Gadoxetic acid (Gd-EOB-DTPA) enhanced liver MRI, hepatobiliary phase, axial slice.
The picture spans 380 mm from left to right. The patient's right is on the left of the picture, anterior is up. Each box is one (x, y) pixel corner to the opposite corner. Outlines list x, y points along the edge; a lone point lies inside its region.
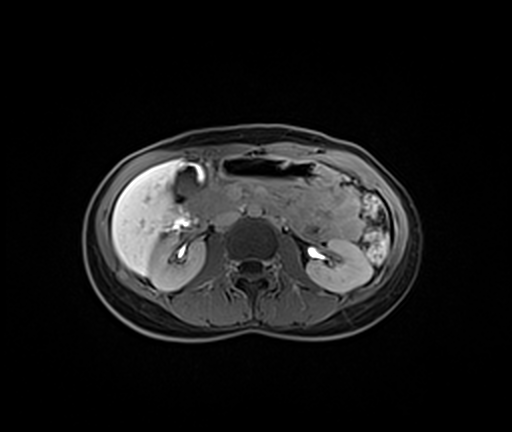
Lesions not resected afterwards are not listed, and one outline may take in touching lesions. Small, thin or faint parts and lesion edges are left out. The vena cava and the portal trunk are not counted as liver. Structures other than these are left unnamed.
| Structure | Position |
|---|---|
| liver | (112, 162) to (175, 273) |
| right paraspinal musculature | (172, 290) to (247, 325) |
| left paraspinal musculature | (260, 284) to (337, 325) |
This slice passes through no resected lesion.